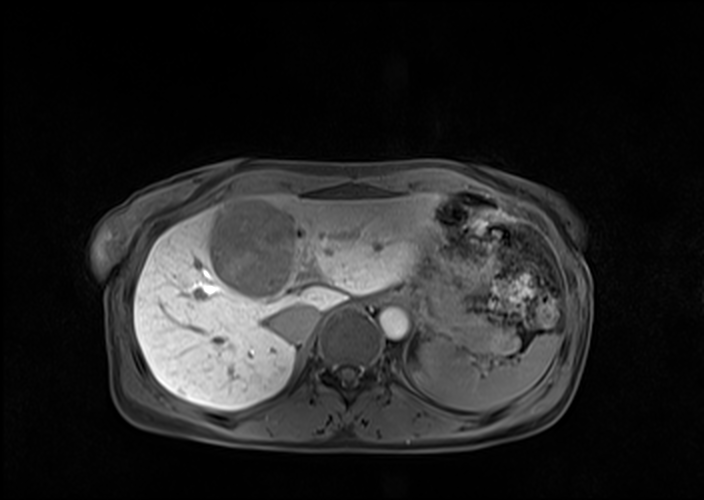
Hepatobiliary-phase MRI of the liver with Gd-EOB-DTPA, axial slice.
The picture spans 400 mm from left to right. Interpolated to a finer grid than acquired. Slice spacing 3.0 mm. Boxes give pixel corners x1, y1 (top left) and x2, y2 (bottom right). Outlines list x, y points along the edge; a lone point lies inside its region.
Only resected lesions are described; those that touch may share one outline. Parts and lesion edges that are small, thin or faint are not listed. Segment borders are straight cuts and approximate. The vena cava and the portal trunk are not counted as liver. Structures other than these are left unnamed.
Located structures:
- Liver: x1=134 y1=194 x2=433 y2=409
- Spleen: x1=414 y1=336 x2=553 y2=407
- Hepatic lesion: x1=210 y1=198 x2=295 y2=299; located in segment IV; 60 mm across on this slice; hypointense to the surrounding liver